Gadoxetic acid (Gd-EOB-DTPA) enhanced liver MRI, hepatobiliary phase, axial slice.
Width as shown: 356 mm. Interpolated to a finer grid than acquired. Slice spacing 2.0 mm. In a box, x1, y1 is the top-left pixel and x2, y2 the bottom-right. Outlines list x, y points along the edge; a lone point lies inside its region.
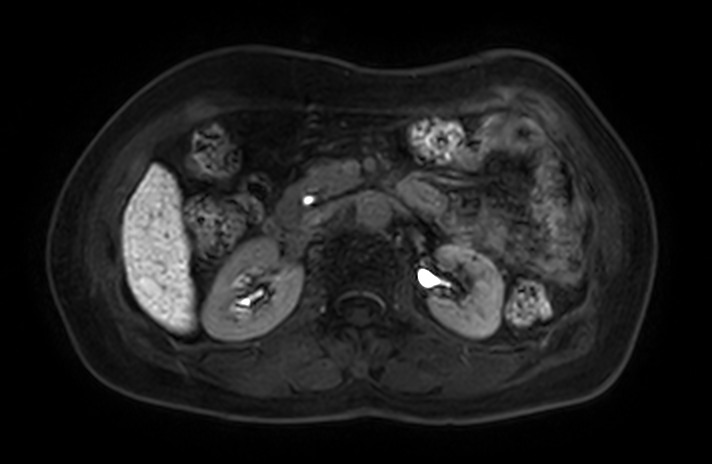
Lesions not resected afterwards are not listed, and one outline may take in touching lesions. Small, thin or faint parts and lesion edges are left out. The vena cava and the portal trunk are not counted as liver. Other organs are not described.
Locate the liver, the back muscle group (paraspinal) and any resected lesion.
The liver occupies x1=124 y1=166 x2=191 y2=329. The right back muscle group (paraspinal) lies at x1=206 y1=334 x2=357 y2=395. Left back muscle group (paraspinal): x1=376 y1=336 x2=521 y2=389.
No lesion that was later resected is cut by this slice.